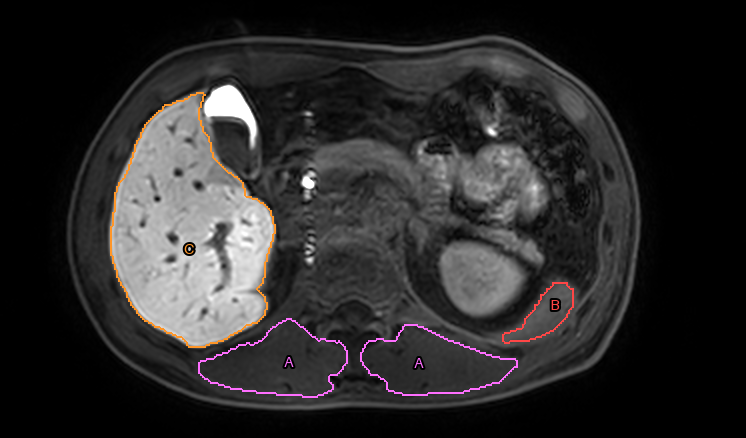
Gadoxetic acid (Gd-EOB-DTPA) enhanced liver MRI, hepatobiliary phase, axial image, with lettered outlines.
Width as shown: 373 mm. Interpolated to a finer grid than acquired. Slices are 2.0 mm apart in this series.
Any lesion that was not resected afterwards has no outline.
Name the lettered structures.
A: paraspinal musculature
B: spleen
C: liver